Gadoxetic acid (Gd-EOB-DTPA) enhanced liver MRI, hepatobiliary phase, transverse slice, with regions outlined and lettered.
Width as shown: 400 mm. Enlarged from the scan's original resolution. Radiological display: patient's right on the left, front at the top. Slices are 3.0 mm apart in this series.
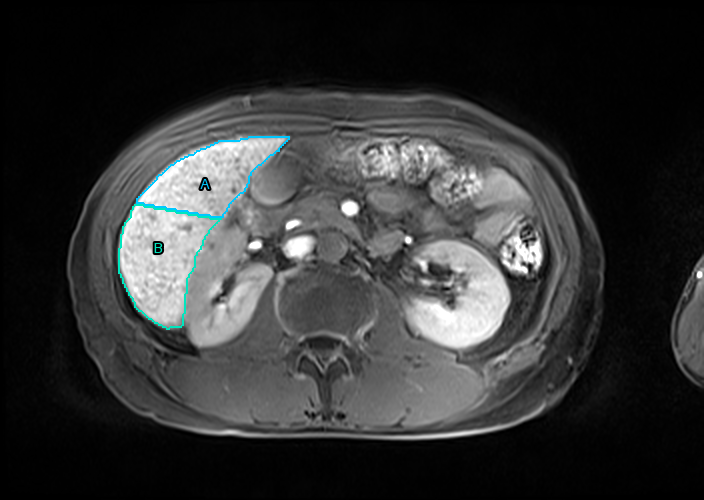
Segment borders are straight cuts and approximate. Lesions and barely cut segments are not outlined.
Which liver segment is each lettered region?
A: segment V (right anterior section, inferior)
B: segment VI (right posterior section, inferior)